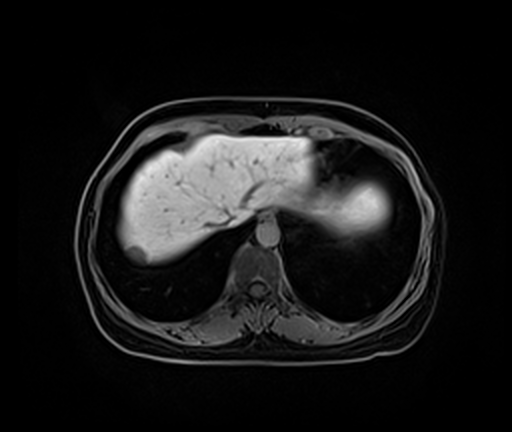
Preoperative liver MRI, hepatobiliary phase (gadoxetate), transverse slice.
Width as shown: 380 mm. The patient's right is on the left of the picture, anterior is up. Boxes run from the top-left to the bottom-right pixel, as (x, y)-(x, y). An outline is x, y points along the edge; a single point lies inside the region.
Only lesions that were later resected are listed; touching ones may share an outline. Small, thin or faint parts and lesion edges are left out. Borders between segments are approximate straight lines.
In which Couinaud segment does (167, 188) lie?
Segment VIII (right anterior section, superior).
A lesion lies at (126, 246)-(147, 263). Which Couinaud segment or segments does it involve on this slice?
Segment VII.
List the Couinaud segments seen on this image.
Segments I, II, IV, VII and VIII.
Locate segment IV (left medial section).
Outline (212, 134) (237, 136) (237, 209) (229, 217) (226, 217) (216, 198) (184, 153) (200, 138).
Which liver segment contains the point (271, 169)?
Segment II (left lateral section, superior).
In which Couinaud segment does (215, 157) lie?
Segment IV (left medial section).